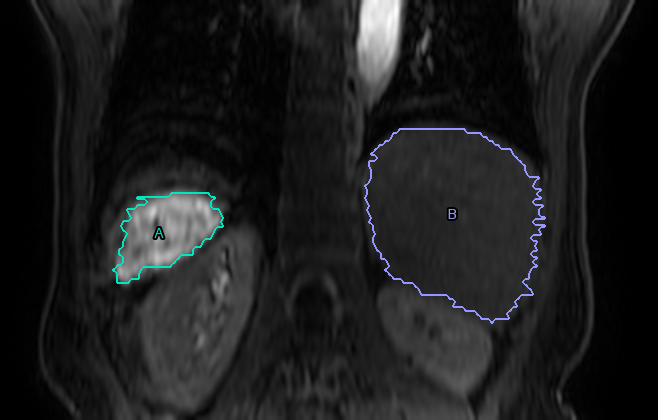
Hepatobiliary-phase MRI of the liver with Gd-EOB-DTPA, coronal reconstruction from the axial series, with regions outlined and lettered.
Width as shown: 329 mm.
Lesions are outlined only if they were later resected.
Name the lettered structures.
A: liver
B: spleen